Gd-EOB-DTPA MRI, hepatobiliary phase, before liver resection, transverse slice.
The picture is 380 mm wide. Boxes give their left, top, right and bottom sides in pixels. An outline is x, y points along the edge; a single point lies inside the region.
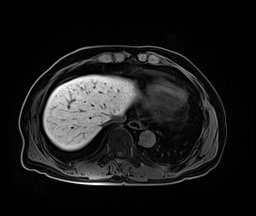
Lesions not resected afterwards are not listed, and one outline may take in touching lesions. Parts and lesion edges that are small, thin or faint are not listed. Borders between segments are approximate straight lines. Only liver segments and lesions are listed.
Segment II lies at (119, 93). Segment IV lies at (90, 88). Segment VII lies at (68, 136). Segment VIII is seen at (63, 107).